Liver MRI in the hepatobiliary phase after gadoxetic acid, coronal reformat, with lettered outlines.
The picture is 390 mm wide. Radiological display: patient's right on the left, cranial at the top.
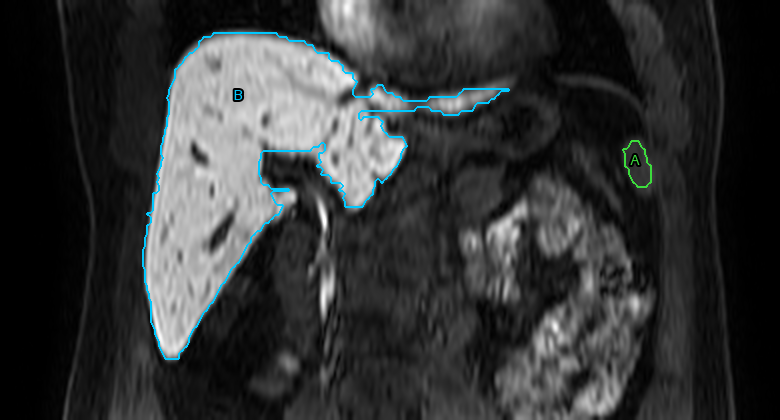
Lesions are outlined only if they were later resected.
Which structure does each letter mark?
A: spleen
B: liver